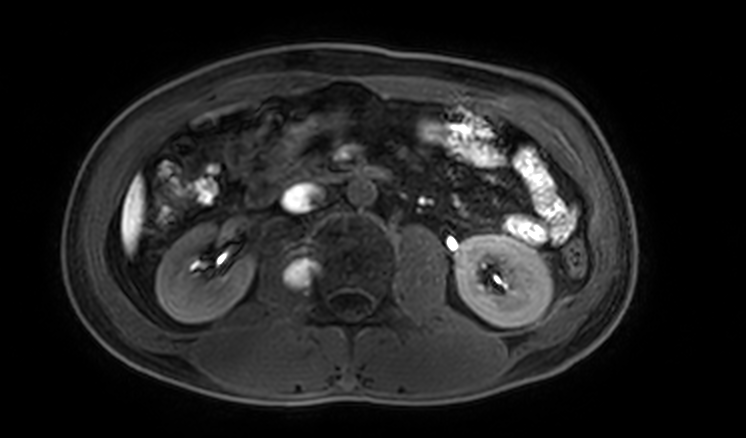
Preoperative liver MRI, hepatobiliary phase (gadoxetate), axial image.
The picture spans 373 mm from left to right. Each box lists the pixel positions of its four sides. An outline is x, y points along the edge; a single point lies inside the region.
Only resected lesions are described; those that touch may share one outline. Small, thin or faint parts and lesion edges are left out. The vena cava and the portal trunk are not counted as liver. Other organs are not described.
{"liver": "left=124, top=172, right=145, bottom=253", "right paraspinal muscle group": "left=192, top=310, right=347, bottom=395", "left paraspinal muscle group": "left=356, top=324, right=507, bottom=393"}
No resected lesion lies on this slice.